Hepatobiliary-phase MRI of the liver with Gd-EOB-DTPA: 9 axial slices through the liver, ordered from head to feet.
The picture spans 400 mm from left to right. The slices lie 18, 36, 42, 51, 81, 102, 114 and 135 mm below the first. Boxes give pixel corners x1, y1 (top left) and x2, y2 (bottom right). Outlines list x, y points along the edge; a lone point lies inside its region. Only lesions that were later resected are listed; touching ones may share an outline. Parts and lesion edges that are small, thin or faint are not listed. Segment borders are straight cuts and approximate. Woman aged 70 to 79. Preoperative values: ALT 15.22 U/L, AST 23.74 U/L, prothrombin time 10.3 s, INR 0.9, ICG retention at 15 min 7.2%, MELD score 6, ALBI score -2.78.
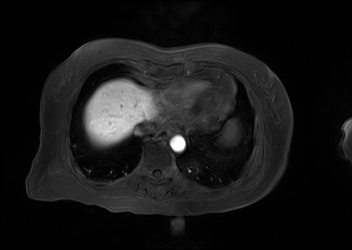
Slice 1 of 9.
Seen here: Couinaud segments II, IV and VIII.
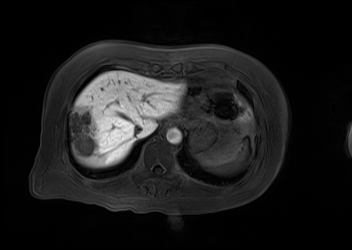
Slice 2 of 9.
Seen here: the liver. Focal liver lesion at x1=70 y1=111 x2=99 y2=156, longest diameter 54 mm here, darker than the surrounding parenchyma.
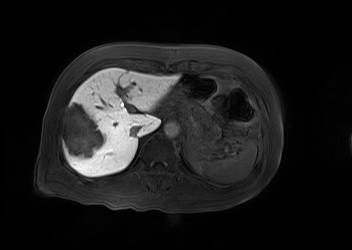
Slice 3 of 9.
Seen here: the liver. Focal liver lesion at x1=63 y1=102 x2=105 y2=157, 66 mm across on this slice, hypointense relative to the liver.
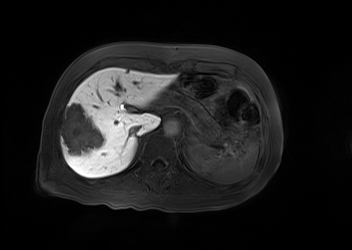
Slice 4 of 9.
Seen here: the liver. Focal liver lesion at x1=62 y1=103 x2=104 y2=154, longest diameter 60 mm here, darker than the surrounding parenchyma.
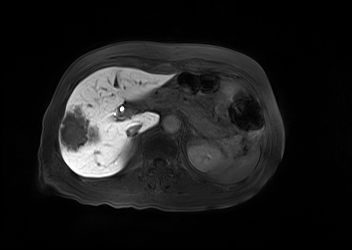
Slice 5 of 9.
Seen here: the liver. Focal liver lesion at x1=60 y1=106 x2=99 y2=151, 54 mm across on this slice, hypointense relative to the liver.
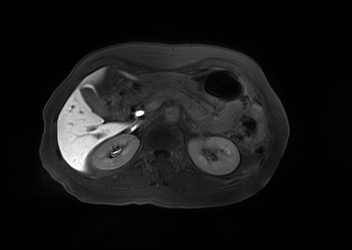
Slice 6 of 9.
Seen here: the liver.
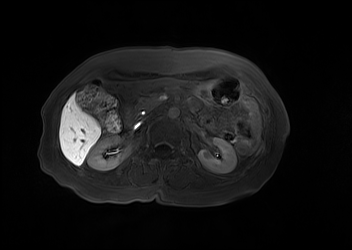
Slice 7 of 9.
Seen here: the liver.
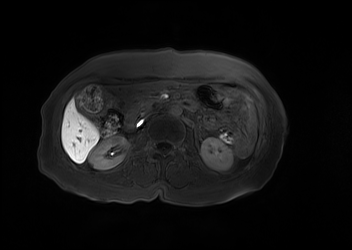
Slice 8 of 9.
Seen here: the liver.
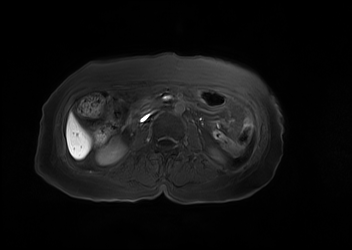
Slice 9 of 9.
Seen here: the liver.
Overall: focal liver lesion, up to 66 mm across; later resected. Histology of the resected specimen: hepatic metastasis.
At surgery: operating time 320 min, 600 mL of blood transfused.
No post-hepatectomy liver failure of grade B or C was recorded.